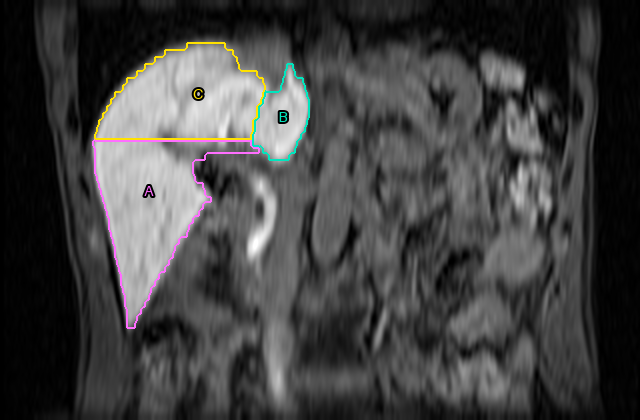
Liver MRI in the hepatobiliary phase after gadoxetic acid, coronal reformat, with lettered outlines.
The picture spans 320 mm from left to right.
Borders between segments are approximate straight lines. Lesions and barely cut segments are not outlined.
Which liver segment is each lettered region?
A: segment V (right anterior section, inferior)
B: segment I (caudate lobe)
C: segment VIII (right anterior section, superior)